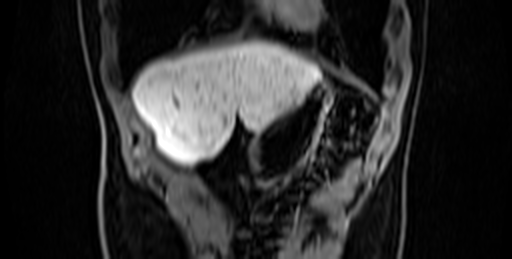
Preoperative liver MRI, hepatobiliary phase (gadoxetate), coronal reconstruction from the axial series.
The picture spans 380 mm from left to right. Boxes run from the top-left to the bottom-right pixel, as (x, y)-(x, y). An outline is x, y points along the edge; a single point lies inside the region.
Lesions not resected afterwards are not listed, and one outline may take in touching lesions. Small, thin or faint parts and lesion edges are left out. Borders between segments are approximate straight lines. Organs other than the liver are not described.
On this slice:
- Segment II (left lateral section, superior): (236, 40)-(319, 76)
- Segment III (left lateral section, inferior): (238, 77)-(317, 128)
- Segment IV (left medial section): (174, 45)-(239, 157)
- Segment V (right anterior section, inferior): outline (136, 101) (175, 101) (173, 124) (181, 157) (171, 157) (160, 148) (152, 126) (138, 112)
- Segment VIII (right anterior section, superior): (134, 61)-(177, 100)
No resected lesion lies on this slice.